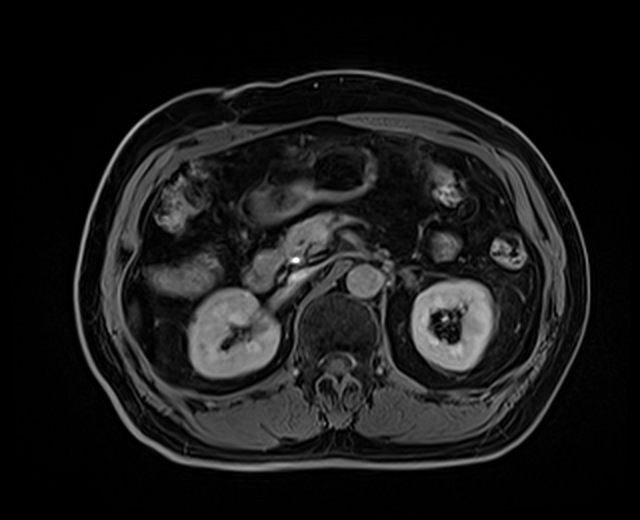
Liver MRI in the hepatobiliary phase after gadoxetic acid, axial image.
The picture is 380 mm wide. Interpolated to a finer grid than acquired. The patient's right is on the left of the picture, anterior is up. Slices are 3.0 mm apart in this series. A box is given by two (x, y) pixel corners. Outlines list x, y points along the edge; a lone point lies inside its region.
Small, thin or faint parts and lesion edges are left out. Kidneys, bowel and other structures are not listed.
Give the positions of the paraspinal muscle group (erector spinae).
The right paraspinal muscle group (erector spinae) occupies (194, 388)-(335, 447). The left paraspinal muscle group (erector spinae) occupies (348, 388)-(487, 439).